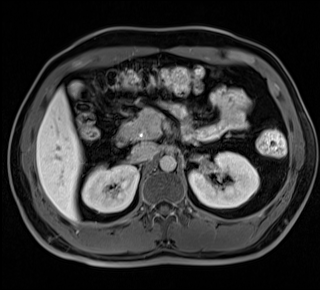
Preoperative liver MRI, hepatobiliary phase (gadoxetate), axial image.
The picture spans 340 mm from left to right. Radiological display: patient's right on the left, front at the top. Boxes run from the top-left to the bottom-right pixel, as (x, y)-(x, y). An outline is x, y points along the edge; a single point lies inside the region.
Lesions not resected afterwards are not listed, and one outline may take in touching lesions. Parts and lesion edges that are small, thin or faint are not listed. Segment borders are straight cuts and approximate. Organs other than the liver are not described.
{"segment V (right anterior section, inferior)": "(56, 134)", "segment VI (right posterior section, inferior)": "(58, 171)"}